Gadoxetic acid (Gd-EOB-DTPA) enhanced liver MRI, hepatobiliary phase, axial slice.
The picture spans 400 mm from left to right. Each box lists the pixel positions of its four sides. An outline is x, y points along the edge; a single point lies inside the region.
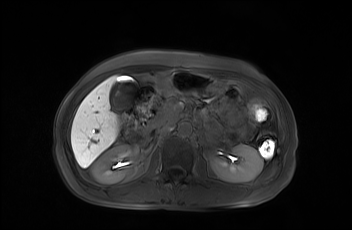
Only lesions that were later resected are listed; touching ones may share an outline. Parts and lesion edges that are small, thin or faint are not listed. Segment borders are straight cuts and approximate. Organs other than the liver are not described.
Segment 5 is seen at (94, 116). Segment 6 is seen at (87, 148). The hepatic lesion lies at left=94, top=123, right=99, bottom=129, in segment 5, measuring 8 mm on this slice.